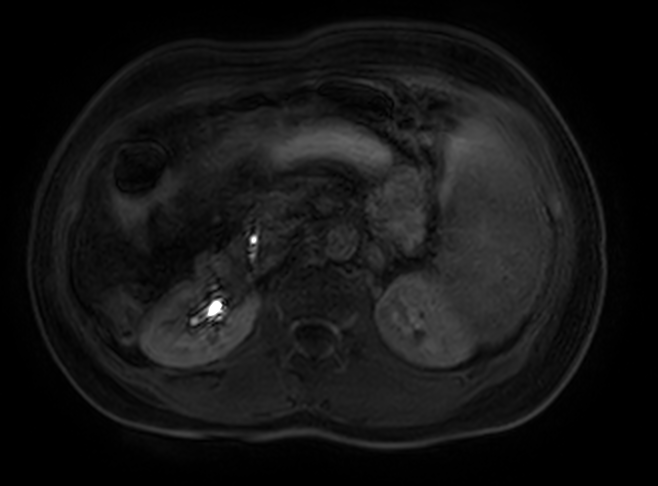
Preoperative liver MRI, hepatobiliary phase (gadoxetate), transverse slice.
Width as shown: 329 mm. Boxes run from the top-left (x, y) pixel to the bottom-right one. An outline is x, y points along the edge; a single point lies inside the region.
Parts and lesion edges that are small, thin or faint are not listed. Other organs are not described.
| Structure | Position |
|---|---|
| spleen | (446, 118) to (543, 339) |